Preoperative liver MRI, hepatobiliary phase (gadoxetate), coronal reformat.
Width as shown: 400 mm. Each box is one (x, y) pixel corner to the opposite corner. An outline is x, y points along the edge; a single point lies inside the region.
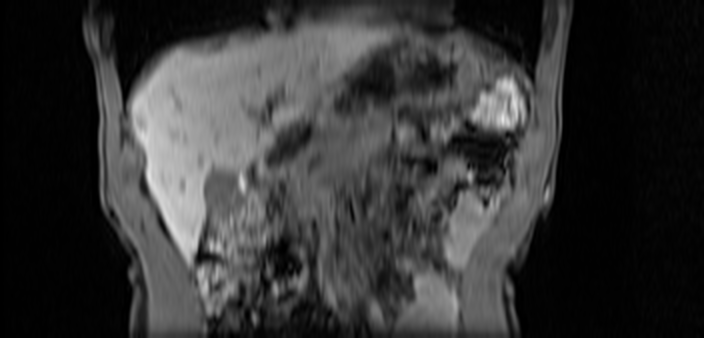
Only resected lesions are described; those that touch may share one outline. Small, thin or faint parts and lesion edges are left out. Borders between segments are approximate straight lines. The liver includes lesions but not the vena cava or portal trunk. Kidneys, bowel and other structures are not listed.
Findings:
- Liver: outline 329,21 394,26 397,35 365,52 284,126 274,125 274,112 286,96 267,96 259,112 269,133 267,146 244,168 211,168 205,175 205,215 195,252 185,258 146,178 146,149 132,125 136,91 164,54 185,42 189,48 210,48 237,37 304,32